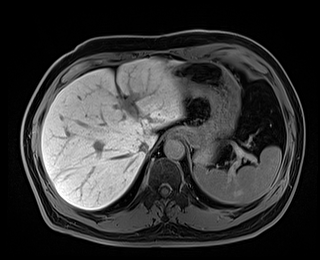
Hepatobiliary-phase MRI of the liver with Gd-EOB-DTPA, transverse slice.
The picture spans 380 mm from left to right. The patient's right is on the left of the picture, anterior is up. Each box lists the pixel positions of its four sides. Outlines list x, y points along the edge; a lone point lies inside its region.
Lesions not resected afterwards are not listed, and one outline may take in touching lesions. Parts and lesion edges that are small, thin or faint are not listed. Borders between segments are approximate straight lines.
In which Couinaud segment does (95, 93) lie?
Segment 4.
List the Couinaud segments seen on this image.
Segments 1, 2, 4, 7 and 8.
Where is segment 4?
Outline (100, 69) (108, 69) (113, 73) (120, 107) (141, 124) (143, 132) (138, 138) (127, 135) (110, 127) (57, 95) (76, 79) (87, 73).
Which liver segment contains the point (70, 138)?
Segment 8.
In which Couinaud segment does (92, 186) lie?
Segment 7.